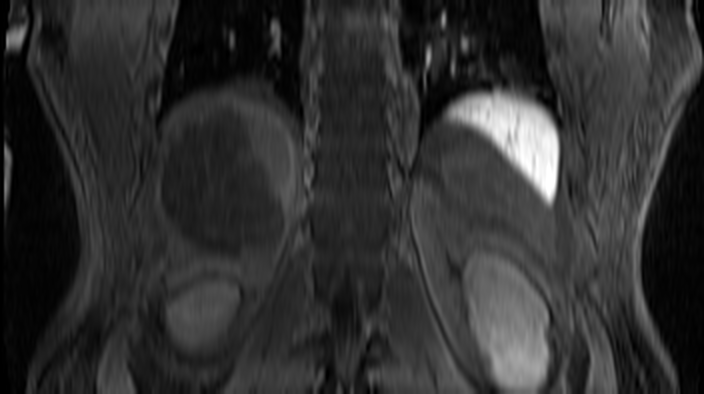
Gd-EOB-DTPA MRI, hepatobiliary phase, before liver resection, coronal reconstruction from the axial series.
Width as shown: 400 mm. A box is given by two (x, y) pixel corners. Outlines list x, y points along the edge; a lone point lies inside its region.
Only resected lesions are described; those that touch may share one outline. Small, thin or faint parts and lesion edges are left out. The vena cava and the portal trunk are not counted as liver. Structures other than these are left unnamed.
The liver lies at box (150, 86)-(301, 282) and outline (467, 92) (516, 92) (519, 99) (538, 99) (541, 109) (553, 118) (559, 143) (559, 177) (552, 208) (542, 196) (536, 195) (528, 180) (508, 164) (484, 134) (477, 134) (470, 122) (455, 122) (452, 116) (444, 115) (454, 100) (464, 99). The spleen occupies outline (441, 129) (488, 142) (489, 152) (505, 161) (513, 177) (530, 185) (533, 197) (543, 198) (553, 223) (550, 251) (531, 251) (508, 221) (481, 221) (452, 201) (434, 170) (438, 161) (430, 146). Focal liver lesion: (152, 105)-(299, 270), longest diameter 102 mm here.